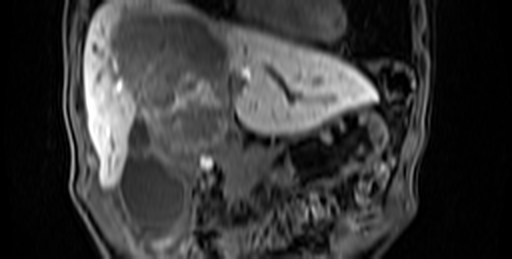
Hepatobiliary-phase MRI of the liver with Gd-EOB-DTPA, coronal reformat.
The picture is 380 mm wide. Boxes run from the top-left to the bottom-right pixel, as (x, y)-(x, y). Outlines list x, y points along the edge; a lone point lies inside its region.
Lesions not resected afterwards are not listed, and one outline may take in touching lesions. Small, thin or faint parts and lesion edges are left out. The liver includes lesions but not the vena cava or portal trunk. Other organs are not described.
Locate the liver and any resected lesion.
The liver lies at outline (104, 0) (183, 0) (226, 28) (278, 32) (280, 40) (319, 45) (341, 57) (343, 65) (359, 69) (379, 99) (343, 108) (323, 120) (321, 128) (298, 133) (229, 124) (225, 144) (202, 149) (188, 173) (143, 161) (152, 150) (140, 146) (150, 144) (150, 134) (130, 133) (121, 176) (114, 185) (103, 185) (84, 95) (82, 49) (90, 17). The liver lesion occupies outline (135, 8) (198, 16) (227, 45) (227, 128) (213, 138) (223, 144) (202, 149) (193, 159) (196, 165) (169, 165) (152, 156) (148, 146) (154, 126) (144, 120) (150, 110) (114, 67) (112, 33), 125 mm across on this slice.